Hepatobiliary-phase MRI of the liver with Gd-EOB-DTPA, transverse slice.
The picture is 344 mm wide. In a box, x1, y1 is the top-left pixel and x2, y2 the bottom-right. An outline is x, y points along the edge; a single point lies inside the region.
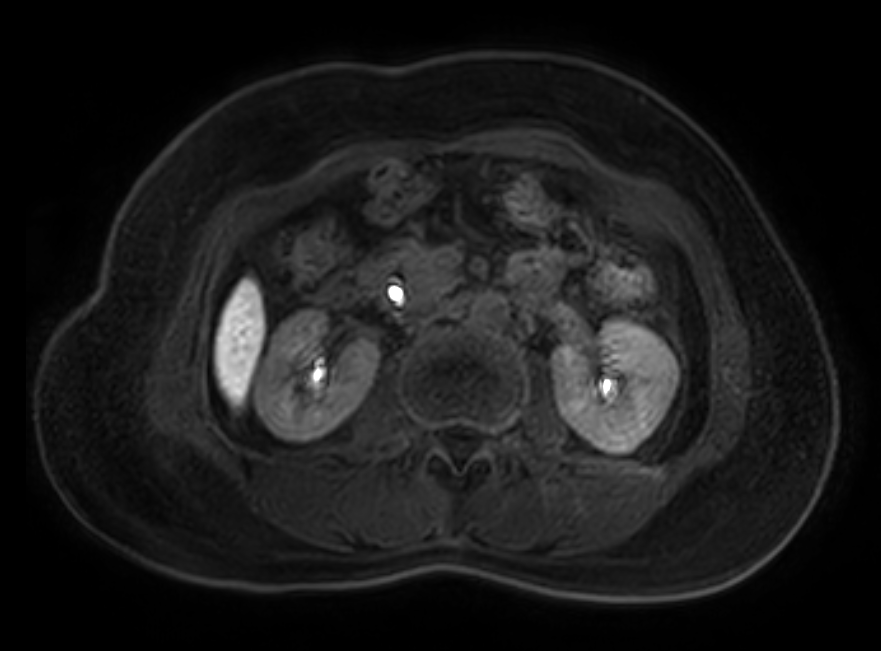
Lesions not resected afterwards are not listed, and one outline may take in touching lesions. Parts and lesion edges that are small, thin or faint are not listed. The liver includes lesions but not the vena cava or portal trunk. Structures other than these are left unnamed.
{"liver": "outline 246,277 262,304 262,332 246,388 233,398 220,378 217,345 233,292", "right paraspinal muscle group (erector spinae)": "outline 383,464 395,466 402,487 425,477 450,497 439,532 434,526 415,541 376,543 351,527 352,539 341,534 351,543 343,552 308,542 260,515 249,486 256,468 349,484", "left paraspinal muscle group (erector spinae)": "outline 564,470 655,477 657,503 628,536 571,555 556,553 555,545 568,535 564,533 545,545 534,541 522,549 477,538 482,525 466,512 470,498 496,479 506,495 523,479 543,482"}
No lesion that was later resected is cut by this slice.